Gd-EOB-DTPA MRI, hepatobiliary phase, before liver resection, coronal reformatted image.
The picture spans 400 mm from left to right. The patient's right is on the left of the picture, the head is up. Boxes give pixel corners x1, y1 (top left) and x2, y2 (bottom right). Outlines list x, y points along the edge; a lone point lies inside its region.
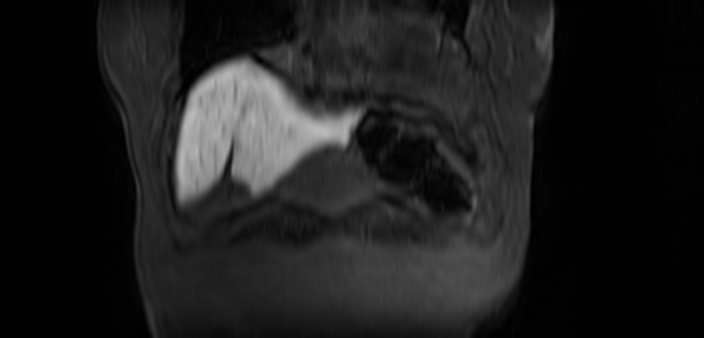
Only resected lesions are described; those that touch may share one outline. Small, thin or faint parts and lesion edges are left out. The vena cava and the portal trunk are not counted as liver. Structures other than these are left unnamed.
Located structures:
- Liver: outline 223,63 256,63 266,69 287,85 291,104 309,116 363,114 344,147 317,147 263,194 246,194 242,180 234,178 232,142 219,178 197,196 201,204 187,205 178,199 174,178 184,112 194,85